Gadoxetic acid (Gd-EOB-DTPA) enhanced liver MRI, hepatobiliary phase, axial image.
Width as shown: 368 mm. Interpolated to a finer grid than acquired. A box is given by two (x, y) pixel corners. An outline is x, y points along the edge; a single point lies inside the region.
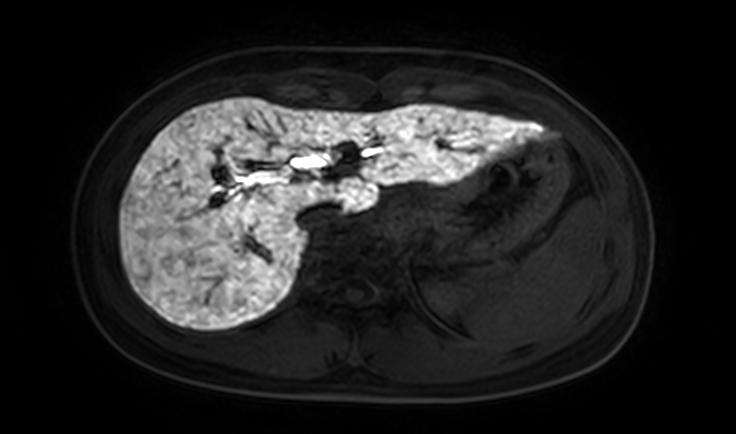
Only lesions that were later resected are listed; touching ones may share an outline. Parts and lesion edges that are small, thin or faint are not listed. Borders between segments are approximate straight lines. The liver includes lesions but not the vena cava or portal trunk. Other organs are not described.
Liver: outline (240, 98) (265, 100) (306, 114) (385, 114) (414, 106) (501, 114) (539, 126) (545, 137) (498, 155) (469, 177) (451, 183) (380, 185) (377, 201) (357, 211) (335, 201) (310, 203) (299, 216) (305, 243) (297, 275) (287, 295) (265, 317) (211, 331) (178, 327) (150, 309) (128, 283) (120, 259) (120, 202) (144, 152) (164, 130) (200, 106). The spleen lies at outline (580, 198) (591, 198) (597, 204) (601, 245) (597, 269) (577, 307) (541, 335) (513, 341) (478, 337) (450, 301) (450, 282) (460, 272) (472, 268) (491, 268) (500, 274) (517, 272) (560, 231) (562, 220).
This slice passes through no resected lesion.